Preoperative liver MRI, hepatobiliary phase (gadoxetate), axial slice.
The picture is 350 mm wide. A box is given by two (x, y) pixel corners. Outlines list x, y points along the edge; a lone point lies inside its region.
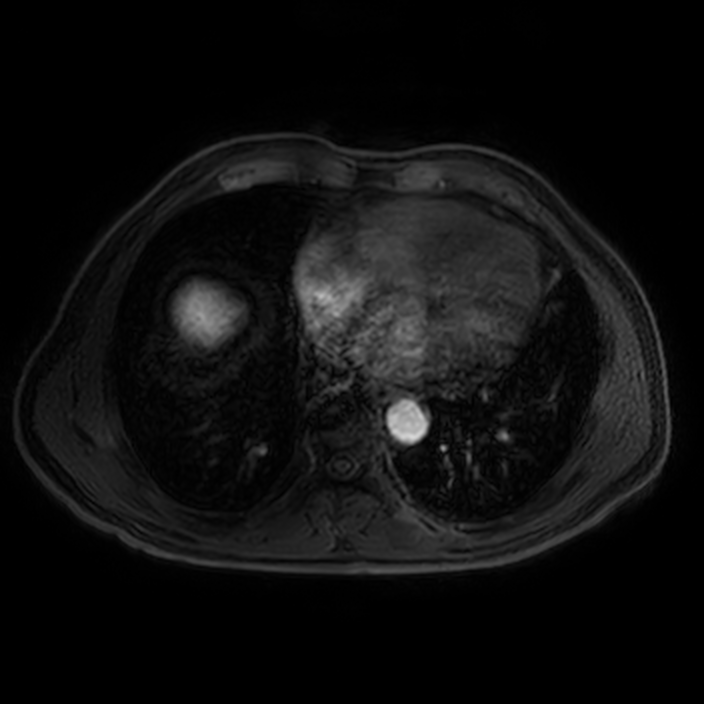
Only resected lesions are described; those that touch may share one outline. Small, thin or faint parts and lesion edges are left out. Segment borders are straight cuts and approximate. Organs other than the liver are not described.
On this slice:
- Segment 8: (204, 316)
No resected lesion lies on this slice.